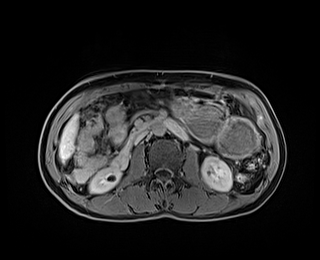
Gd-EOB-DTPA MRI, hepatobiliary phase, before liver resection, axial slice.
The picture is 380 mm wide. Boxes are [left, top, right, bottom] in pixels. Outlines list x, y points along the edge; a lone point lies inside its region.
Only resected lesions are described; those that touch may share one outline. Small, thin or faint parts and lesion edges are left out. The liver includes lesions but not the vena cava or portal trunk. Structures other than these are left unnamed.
The liver is seen at [59, 113, 78, 164]. The right paraspinal musculature occupies [92, 186, 160, 213]. The left paraspinal musculature lies at [167, 188, 228, 215].
No resected lesion lies on this slice.